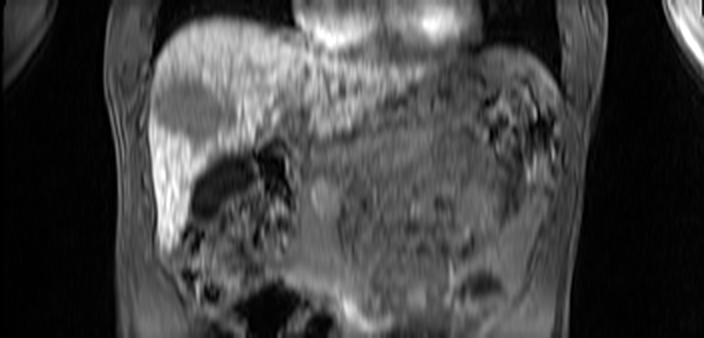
Preoperative liver MRI, hepatobiliary phase (gadoxetate), coronal reformatted image.
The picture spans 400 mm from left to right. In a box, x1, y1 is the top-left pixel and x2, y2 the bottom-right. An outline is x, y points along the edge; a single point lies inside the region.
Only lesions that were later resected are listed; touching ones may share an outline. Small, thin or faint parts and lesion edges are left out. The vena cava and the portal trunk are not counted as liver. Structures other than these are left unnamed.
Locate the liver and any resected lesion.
The liver occupies outline 213,16 254,21 263,32 323,63 388,63 391,69 418,63 425,72 334,131 314,130 310,105 259,120 254,142 238,142 207,159 189,191 189,215 179,241 159,247 148,120 156,64 183,26. The focal liver lesion is seen at outline 169,69 198,69 199,77 208,79 215,93 221,96 225,114 214,142 189,147 187,142 176,141 177,137 186,135 184,131 171,131 168,126 158,125 152,107 158,85 164,83, measuring 49 mm on this slice, hypointense relative to the liver.